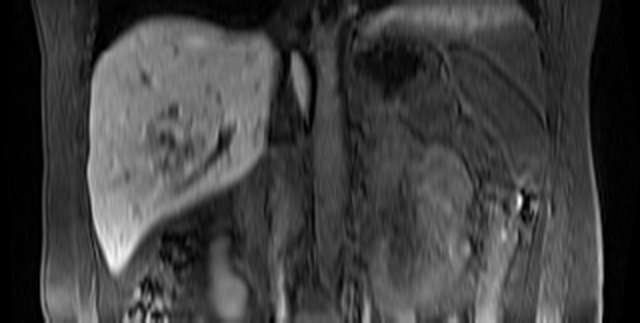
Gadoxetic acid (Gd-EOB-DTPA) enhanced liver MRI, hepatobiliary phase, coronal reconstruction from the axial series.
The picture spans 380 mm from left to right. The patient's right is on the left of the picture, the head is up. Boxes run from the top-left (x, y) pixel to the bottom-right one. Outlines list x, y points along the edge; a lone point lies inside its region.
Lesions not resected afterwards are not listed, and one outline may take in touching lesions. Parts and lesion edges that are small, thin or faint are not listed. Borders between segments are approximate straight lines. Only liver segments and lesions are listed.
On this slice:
- Segment I (caudate lobe): outline 293,56 298,56 299,60 303,62 305,68 305,75 307,78 307,101 304,107 302,106 302,103 298,101 294,90 294,83 292,80
- Segment II (left lateral section, superior): (394, 17)
- Segment V (right anterior section, inferior): outline 90,113 265,113 265,116 255,129 257,152 247,167 200,199 159,214 137,237 121,270 111,271 94,224 88,183
- Segment VIII (right anterior section, superior): outline 157,15 180,15 183,21 207,21 217,31 234,31 237,36 262,36 273,52 265,112 90,112 92,78 100,57 127,31 132,31 138,21 154,21
- Liver lesion: outline 151,118 191,119 189,126 195,129 197,137 191,144 191,167 183,170 183,178 168,178 160,168 150,167 152,160 144,147 144,139 148,137 146,124; located in segment V; longest diameter 40 mm here